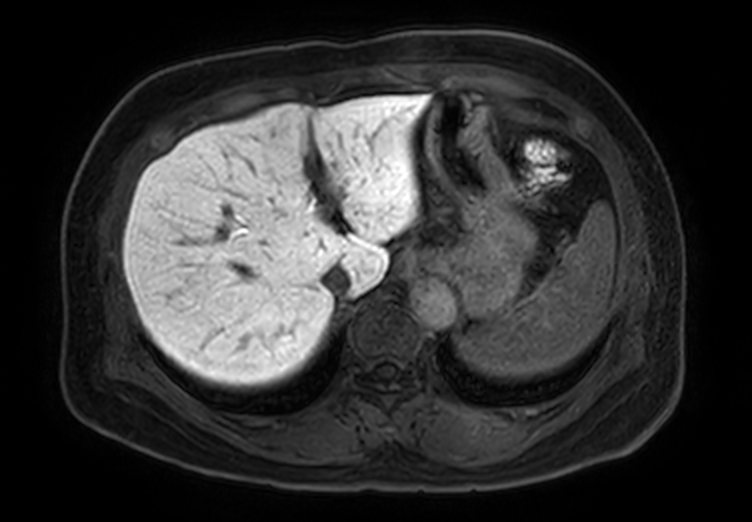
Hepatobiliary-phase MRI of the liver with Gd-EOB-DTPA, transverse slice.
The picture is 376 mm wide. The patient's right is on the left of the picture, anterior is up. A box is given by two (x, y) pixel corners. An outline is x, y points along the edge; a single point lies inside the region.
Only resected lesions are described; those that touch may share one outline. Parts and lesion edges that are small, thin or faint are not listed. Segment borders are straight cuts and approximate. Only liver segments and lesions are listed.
{"segment I": "outline (326, 230) (340, 234) (355, 232) (381, 244) (387, 252) (383, 277) (367, 291) (352, 295) (346, 270) (324, 261) (322, 236)", "segment III": "outline (372, 96) (427, 98) (409, 128) (407, 142) (415, 188) (413, 217) (381, 243) (356, 233) (346, 219) (344, 188) (332, 175) (314, 141) (308, 115) (308, 108) (315, 112)", "segment IV": "outline (282, 104) (307, 108) (313, 139) (303, 158) (303, 175) (315, 213) (329, 228) (321, 236) (323, 259) (200, 131) (245, 120)", "segment VII": "outline (124, 266) (319, 280) (331, 294) (333, 307) (319, 341) (295, 369) (261, 383) (216, 381) (184, 367) (158, 345) (140, 317)", "segment VIII": "outline (196, 132) (201, 132) (329, 266) (319, 279) (124, 265) (126, 224) (144, 170)"}
This slice passes through no resected lesion.